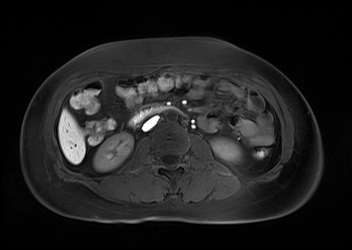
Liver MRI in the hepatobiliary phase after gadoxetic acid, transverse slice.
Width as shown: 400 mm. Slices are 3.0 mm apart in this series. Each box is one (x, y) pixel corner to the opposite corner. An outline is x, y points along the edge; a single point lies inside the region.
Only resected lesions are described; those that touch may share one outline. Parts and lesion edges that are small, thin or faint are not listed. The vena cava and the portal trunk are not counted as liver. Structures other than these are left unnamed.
The liver is seen at (59, 108) to (84, 163). The right paraspinal muscle group occupies (103, 174) to (168, 200). The left paraspinal muscle group occupies (179, 171) to (239, 200).
No lesion that was later resected is cut by this slice.